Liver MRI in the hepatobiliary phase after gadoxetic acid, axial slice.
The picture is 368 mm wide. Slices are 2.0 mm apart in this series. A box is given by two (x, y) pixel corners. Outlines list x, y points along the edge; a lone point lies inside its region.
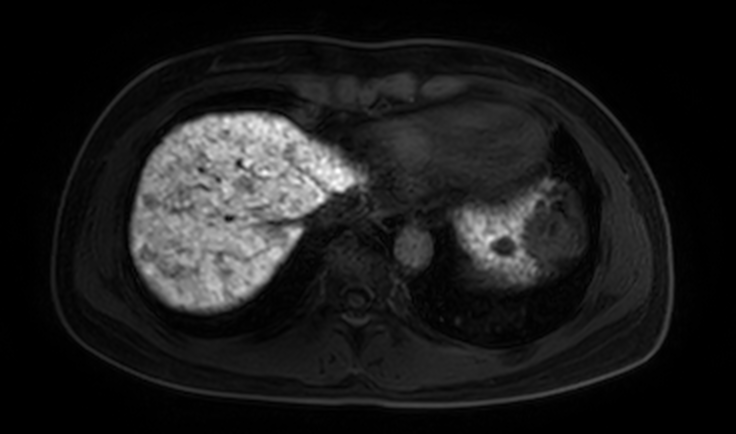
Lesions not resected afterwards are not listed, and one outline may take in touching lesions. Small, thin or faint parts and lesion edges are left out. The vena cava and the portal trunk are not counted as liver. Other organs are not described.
The liver occupies (130, 114)-(357, 311) and (454, 186)-(587, 279). The focal liver lesion is seen at (496, 238)-(513, 255) and (522, 186)-(587, 261), measuring 41 mm on this slice (largest piece), darker than the surrounding parenchyma.